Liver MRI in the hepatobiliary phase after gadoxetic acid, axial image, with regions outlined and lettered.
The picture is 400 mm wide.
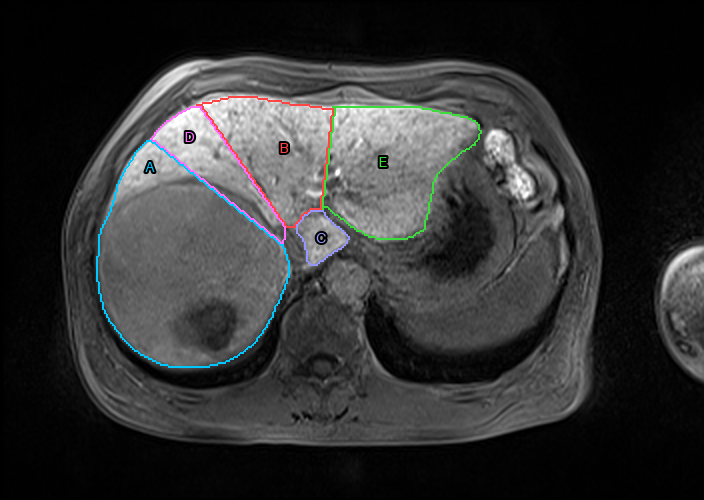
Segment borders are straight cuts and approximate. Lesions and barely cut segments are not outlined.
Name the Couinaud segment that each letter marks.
A: segment 7
B: segment 4
C: segment 1
D: segment 8
E: segment 2